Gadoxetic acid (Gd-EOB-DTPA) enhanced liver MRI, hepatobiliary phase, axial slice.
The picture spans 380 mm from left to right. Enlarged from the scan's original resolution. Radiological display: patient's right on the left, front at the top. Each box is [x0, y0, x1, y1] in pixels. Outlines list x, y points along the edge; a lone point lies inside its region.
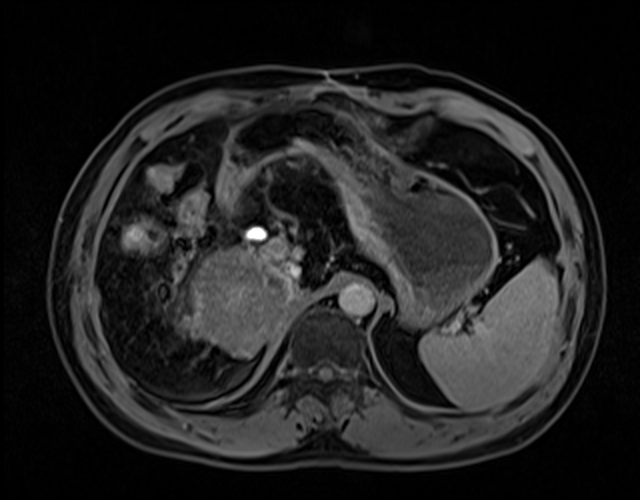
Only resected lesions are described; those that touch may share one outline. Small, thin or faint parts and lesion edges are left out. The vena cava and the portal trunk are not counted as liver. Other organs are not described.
The spleen is seen at [420, 262, 553, 405]. The hepatic lesion lies at [188, 246, 309, 359], 77 mm across on this slice.